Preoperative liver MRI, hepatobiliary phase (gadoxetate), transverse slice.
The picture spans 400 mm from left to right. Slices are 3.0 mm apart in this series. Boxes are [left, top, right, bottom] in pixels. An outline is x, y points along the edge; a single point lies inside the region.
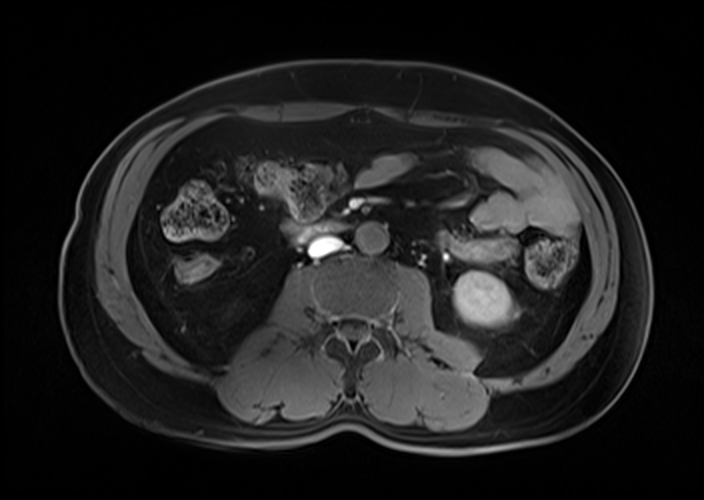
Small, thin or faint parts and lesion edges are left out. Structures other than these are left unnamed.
The right paraspinal muscle group (erector spinae) occupies [220, 338, 339, 421]. The left paraspinal muscle group (erector spinae) occupies [360, 348, 483, 431].